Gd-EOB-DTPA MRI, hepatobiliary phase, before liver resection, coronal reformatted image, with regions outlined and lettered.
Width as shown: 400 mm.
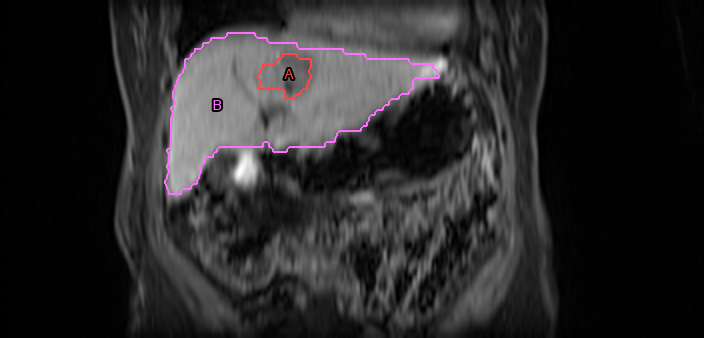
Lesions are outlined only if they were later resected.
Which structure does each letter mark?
A: focal liver lesion (later resected)
B: liver